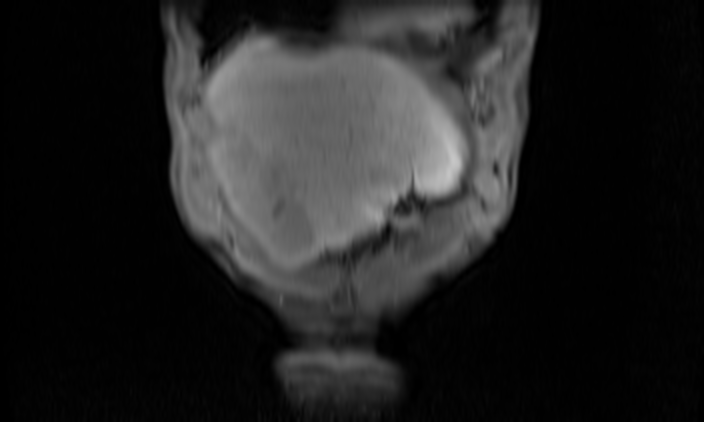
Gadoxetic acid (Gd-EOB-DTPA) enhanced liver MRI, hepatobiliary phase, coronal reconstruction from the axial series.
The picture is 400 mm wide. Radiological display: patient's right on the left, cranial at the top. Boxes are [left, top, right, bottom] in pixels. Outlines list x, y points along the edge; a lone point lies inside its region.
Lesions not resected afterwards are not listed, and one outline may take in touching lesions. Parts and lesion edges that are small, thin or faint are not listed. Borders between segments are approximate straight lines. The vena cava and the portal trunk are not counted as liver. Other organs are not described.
On this slice:
- Liver: outline 261,42 303,58 356,47 415,69 433,90 452,90 441,98 457,106 465,133 467,172 459,188 447,199 422,199 412,174 397,204 383,212 386,226 323,252 318,263 269,263 258,238 230,214 212,172 208,138 220,122 206,104 216,69